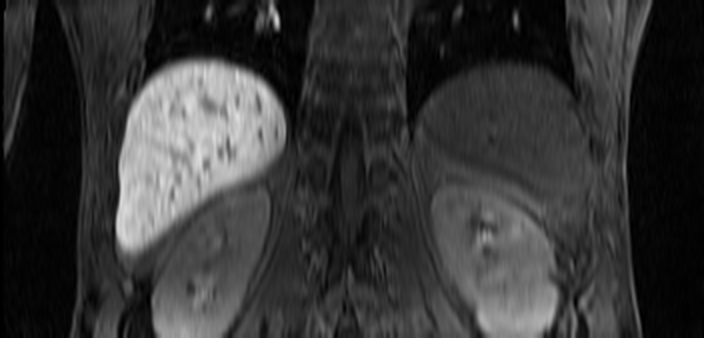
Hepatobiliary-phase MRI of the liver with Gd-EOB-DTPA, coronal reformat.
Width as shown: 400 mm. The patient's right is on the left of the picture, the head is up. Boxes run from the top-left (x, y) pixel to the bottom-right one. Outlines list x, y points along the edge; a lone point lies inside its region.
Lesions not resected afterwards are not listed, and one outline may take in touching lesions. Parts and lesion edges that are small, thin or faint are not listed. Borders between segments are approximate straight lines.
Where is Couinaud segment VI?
Outline 119,169 259,169 259,172 247,173 238,184 225,184 222,189 203,194 174,226 143,252 120,252 116,246.
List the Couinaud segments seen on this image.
Couinaud segments VI and VII.
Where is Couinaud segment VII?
Outline 185,58 224,58 249,74 261,75 275,104 281,107 283,122 277,157 266,168 120,168 122,138 134,96 147,79 166,69 169,63 182,63.
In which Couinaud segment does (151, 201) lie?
Couinaud segment VI.
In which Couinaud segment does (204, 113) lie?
Couinaud segment VII.